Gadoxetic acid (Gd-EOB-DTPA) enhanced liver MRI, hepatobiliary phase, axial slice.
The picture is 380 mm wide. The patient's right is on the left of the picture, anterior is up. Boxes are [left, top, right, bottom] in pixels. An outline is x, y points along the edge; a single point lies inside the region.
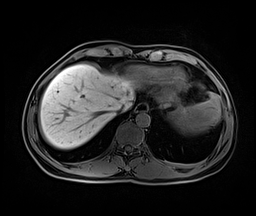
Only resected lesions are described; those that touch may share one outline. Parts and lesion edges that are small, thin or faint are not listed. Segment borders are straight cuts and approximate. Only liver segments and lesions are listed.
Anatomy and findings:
- S1: outline 129,102 132,102 131,103 132,104 131,105 130,105 128,107 128,108 127,108 123,112 122,112 122,109 123,108 123,105 124,105 126,103 128,103
- S2: outline 116,76 118,76 124,80 134,91 135,99 133,101 126,101 120,104
- S4: outline 77,64 89,64 95,67 96,70 100,74 110,76 115,75 119,103 66,67 72,67
- S7: [40, 115, 115, 147]
- S8: outline 64,68 68,69 119,104 120,107 113,112 115,114 56,116 41,118 41,102 46,88 58,73